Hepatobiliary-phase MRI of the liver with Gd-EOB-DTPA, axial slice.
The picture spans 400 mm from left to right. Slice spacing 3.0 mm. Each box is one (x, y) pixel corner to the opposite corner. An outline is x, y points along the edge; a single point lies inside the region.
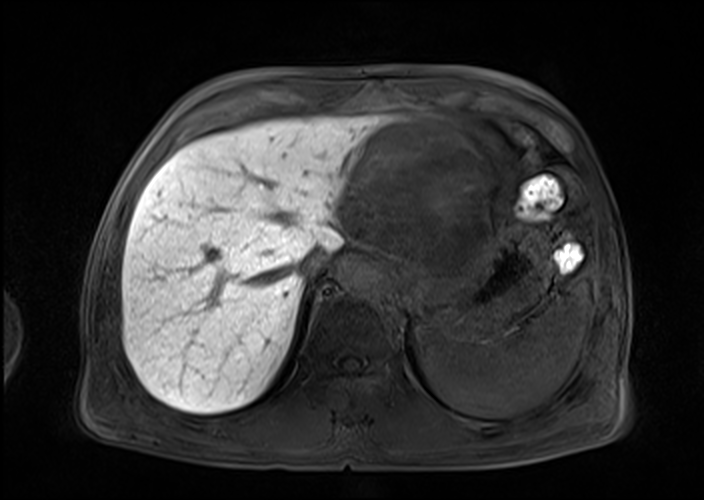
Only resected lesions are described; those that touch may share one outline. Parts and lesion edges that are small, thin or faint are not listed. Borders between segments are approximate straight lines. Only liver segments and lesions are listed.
Segment 1 is seen at (328, 238). Segment 2 is seen at (419, 187). Segment 4 is seen at (262, 169). Segment 7 lies at (206, 352). Segment 8 lies at (181, 238). Focal liver lesion: (332, 114) to (501, 267), in segment 2, longest diameter 100 mm here, darker than the surrounding parenchyma.